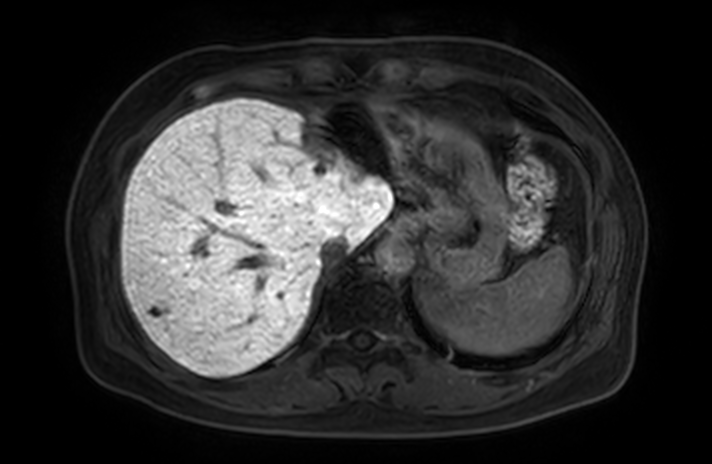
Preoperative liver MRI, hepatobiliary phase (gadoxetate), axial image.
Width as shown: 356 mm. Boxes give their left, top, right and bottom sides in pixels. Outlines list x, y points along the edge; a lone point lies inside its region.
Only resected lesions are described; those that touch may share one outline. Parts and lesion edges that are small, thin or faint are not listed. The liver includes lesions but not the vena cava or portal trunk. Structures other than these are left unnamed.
On this slice:
- Liver: left=122, top=98, right=393, bottom=375
- Spleen: left=422, top=246, right=571, bottom=353
This slice passes through no resected lesion.